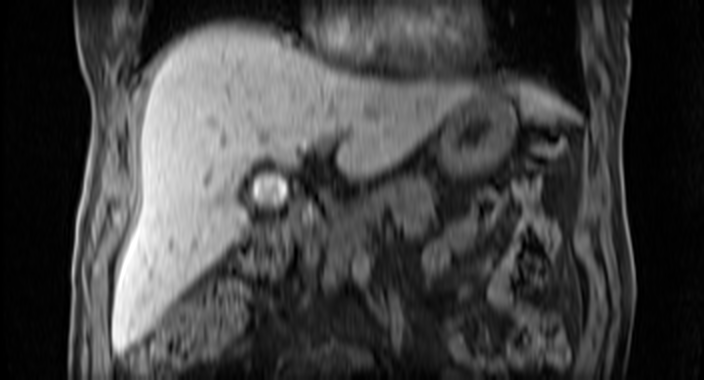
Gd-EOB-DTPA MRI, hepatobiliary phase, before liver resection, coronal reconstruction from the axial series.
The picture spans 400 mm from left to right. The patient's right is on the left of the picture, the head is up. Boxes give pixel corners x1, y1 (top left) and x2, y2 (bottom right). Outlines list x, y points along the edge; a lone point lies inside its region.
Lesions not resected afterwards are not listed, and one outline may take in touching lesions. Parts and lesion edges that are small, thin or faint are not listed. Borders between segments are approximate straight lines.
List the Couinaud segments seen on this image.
S2, S3, S4, S5 and S8.
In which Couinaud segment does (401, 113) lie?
S2.
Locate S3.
Outline 343,142 413,143 413,146 390,168 369,173 367,178 350,178 338,162.
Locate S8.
Outline 215,21 230,21 232,26 239,27 239,109 257,122 265,138 265,152 142,152 146,106 166,54 189,32 198,32 201,26 213,26.